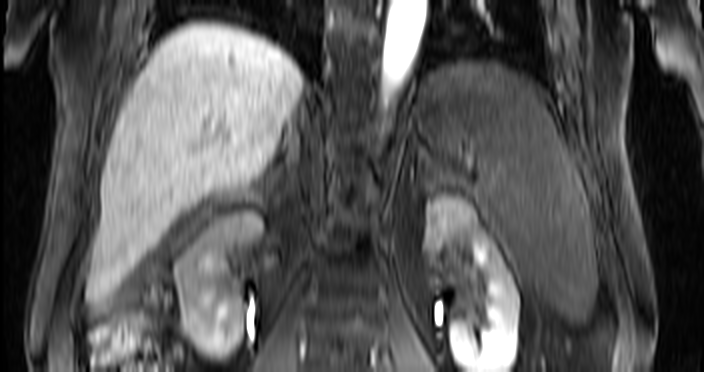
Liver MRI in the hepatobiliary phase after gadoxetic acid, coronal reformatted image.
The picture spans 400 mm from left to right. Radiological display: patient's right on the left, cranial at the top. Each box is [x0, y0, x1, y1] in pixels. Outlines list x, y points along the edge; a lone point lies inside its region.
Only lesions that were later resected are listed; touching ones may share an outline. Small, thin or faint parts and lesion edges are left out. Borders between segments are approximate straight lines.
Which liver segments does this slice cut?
Couinaud segments VI and VII.
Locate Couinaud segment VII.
Outline 201,17 240,23 243,29 266,35 275,47 281,47 305,77 297,94 299,103 289,109 124,109 144,79 144,71 150,68 148,59 160,50 160,42 174,35 183,23 198,23.
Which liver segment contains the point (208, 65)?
Couinaud segment VII.
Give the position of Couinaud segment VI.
Outline 123,110 293,114 279,129 273,161 256,179 245,179 234,191 213,191 194,208 181,208 159,248 149,249 145,260 125,274 121,289 91,313 84,286 96,222 102,219 102,170.
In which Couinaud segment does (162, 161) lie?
Couinaud segment VI.